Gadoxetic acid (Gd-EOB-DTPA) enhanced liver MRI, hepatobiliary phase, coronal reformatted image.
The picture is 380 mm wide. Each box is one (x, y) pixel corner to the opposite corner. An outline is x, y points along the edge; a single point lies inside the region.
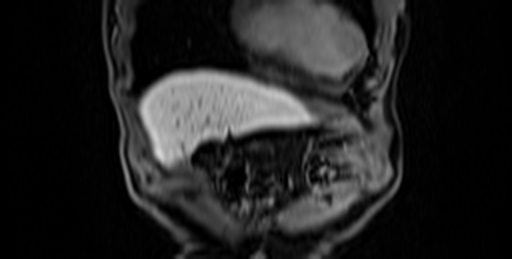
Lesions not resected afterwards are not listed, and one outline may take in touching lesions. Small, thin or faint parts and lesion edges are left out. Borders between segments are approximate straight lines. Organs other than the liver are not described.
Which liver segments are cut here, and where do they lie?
Segment II lies at outline 232,73 235,77 246,77 249,81 268,85 271,89 282,89 293,100 232,100. Segment III: outline 232,101 298,101 300,105 305,106 313,120 309,124 293,124 291,128 282,128 279,124 277,128 253,128 250,133 231,133 228,128 228,114 232,108. Segment IV occupies outline 196,69 231,73 231,108 227,114 227,132 224,137 206,137 204,141 198,141 190,153 176,157 176,126 180,120 180,106 184,95 184,73 194,73. Segment V is seen at outline 144,101 181,101 179,120 175,126 177,148 172,161 161,161 154,152 152,138 142,116. Segment VIII lies at outline 175,73 183,73 183,87 181,90 183,95 181,100 144,100 149,89 152,89 165,77 172,77.
No lesion that was later resected is cut by this slice.